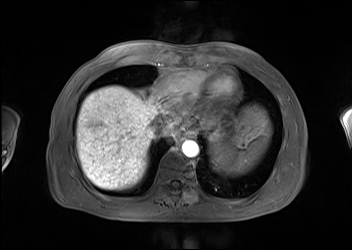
Hepatobiliary-phase MRI of the liver with Gd-EOB-DTPA, transverse slice.
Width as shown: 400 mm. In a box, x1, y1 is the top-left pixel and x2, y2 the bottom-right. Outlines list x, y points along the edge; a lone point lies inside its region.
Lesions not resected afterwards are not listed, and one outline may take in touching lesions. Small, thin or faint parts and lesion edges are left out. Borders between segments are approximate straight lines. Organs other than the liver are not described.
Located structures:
- Segment 4: outline 111,86 122,87 130,91 143,101 149,102 155,107 156,113 150,120 99,90 102,88
- Segment 7: outline 150,131 152,133 152,136 146,150 145,168 142,175 135,183 123,188 105,188 97,185 87,176 80,158
- Segment 8: outline 98,90 149,120 148,128 150,130 80,157 77,146 77,124 79,114 86,98
- Liver lesion: x1=86 y1=119 x2=103 y2=128; located in segment 8; 21 mm across on this slice; darker than the surrounding parenchyma